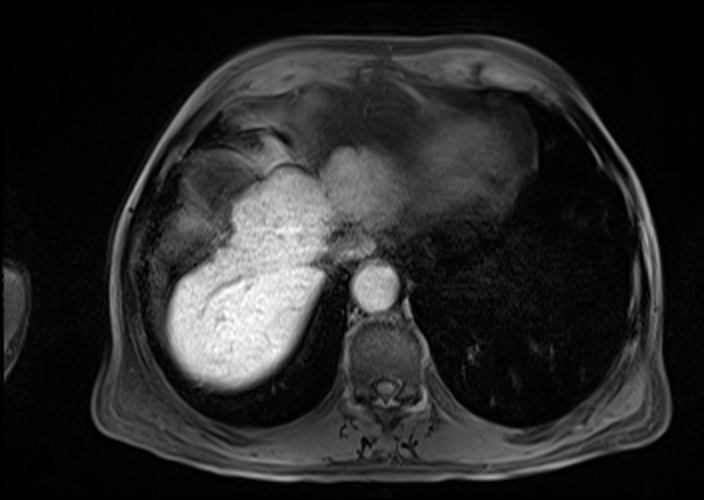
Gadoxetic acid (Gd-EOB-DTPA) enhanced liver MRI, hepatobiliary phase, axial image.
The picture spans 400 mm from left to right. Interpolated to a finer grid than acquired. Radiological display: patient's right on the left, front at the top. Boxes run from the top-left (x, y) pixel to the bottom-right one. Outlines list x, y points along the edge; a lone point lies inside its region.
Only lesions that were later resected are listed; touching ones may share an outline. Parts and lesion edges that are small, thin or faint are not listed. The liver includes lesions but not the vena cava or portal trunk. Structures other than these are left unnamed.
The liver is seen at outline 340,150 371,152 387,162 395,182 391,209 371,221 342,215 327,232 309,262 321,274 319,285 293,341 271,367 239,385 190,373 170,341 170,316 178,284 230,243 236,231 234,208 254,188 280,170 319,178.
This slice passes through no resected lesion.